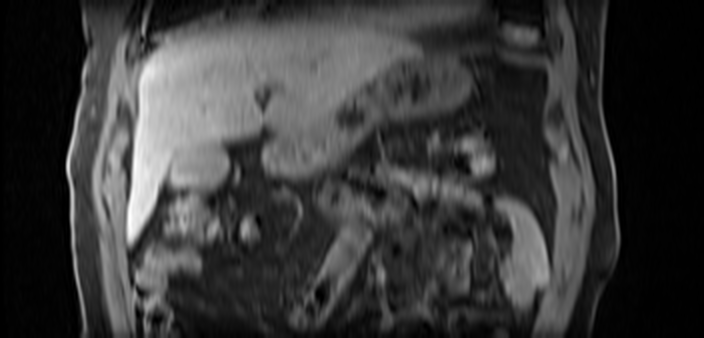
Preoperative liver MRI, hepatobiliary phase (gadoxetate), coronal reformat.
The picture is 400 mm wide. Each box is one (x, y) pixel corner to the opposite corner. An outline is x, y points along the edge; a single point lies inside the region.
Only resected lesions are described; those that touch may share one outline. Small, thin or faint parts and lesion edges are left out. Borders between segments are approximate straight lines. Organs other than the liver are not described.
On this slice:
- Segment 2: outline 282,16 285,21 308,21 310,26 368,26 371,32 400,32 411,42 421,43 419,56 389,62 365,83 283,84
- Segment 3: outline 281,84 357,85 357,88 330,115 321,115 310,126 269,126 264,111
- Segment 4: outline 229,16 281,16 281,83 261,83 255,91 265,120 252,136 231,136 228,142 199,147 194,136 174,130 174,37 198,32 200,27 190,25 191,21 226,21
- Segment 5: outline 138,127 173,127 185,137 194,137 197,146 183,147 169,159 149,215 135,233 133,246 129,247 128,207
- Segment 8: outline 171,37 173,37 173,126 138,126 140,120 140,80 152,54 156,53 162,43 168,42